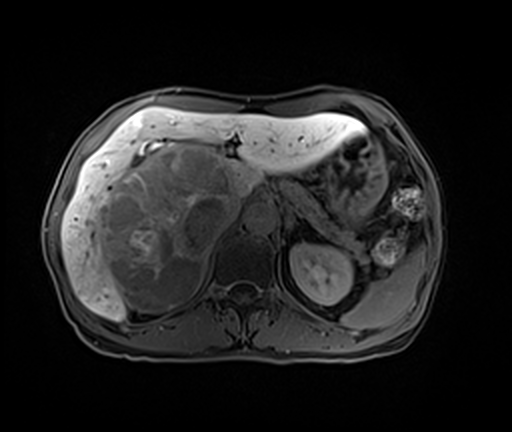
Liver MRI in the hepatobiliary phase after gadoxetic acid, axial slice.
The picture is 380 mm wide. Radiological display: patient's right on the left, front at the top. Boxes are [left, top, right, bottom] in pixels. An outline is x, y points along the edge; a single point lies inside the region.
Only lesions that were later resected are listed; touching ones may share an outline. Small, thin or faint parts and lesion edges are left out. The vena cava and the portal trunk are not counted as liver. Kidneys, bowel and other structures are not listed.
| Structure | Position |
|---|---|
| liver | outline 146,106 194,112 263,112 270,118 329,112 357,120 367,133 352,137 299,171 264,173 253,191 233,200 229,227 209,258 201,287 191,297 167,311 138,311 126,303 123,317 114,319 82,303 62,251 62,222 88,160 122,122 |
| spleen | outline 420,246 425,248 425,255 415,293 407,307 395,319 381,325 346,325 340,321 370,293 370,288 376,282 383,282 399,270 |
| right paraspinal musculature | outline 202,304 207,306 205,309 216,324 230,308 237,314 239,331 234,335 227,327 223,328 225,335 231,338 229,345 176,349 140,345 130,339 142,332 173,330 180,320 197,312 |
| left paraspinal musculature | [248, 312, 355, 349] |
| hepatic lesion | [100, 146, 233, 311]; 131 mm across on this slice; hypointense relative to the liver |